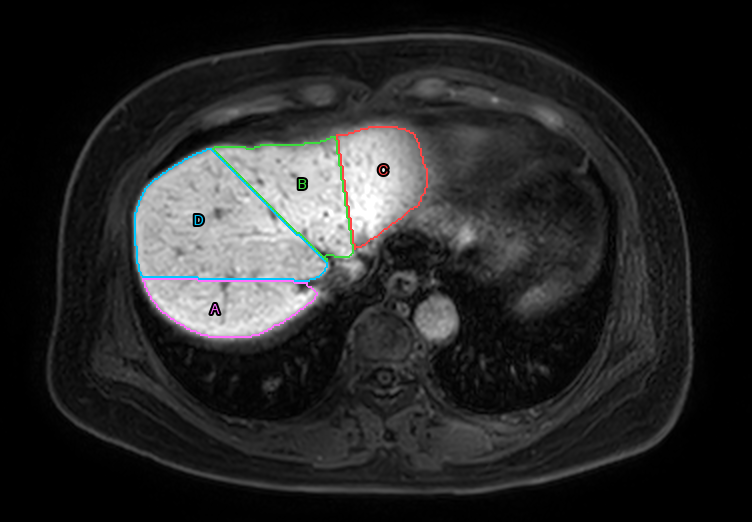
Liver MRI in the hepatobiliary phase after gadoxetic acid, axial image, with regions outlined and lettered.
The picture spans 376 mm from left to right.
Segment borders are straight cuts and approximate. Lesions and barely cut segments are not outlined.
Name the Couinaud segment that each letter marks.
A: segment VII (right posterior section, superior)
B: segment IV (left medial section)
C: segment II (left lateral section, superior)
D: segment VIII (right anterior section, superior)